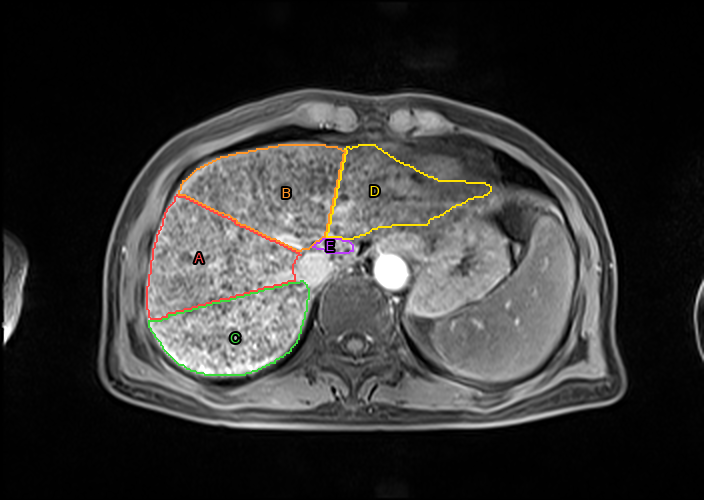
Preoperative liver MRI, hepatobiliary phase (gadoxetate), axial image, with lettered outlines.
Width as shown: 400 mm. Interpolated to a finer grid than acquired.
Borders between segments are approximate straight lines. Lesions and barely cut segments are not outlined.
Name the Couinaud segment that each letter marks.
A: segment VIII
B: segment IV
C: segment VII
D: segment II
E: segment I